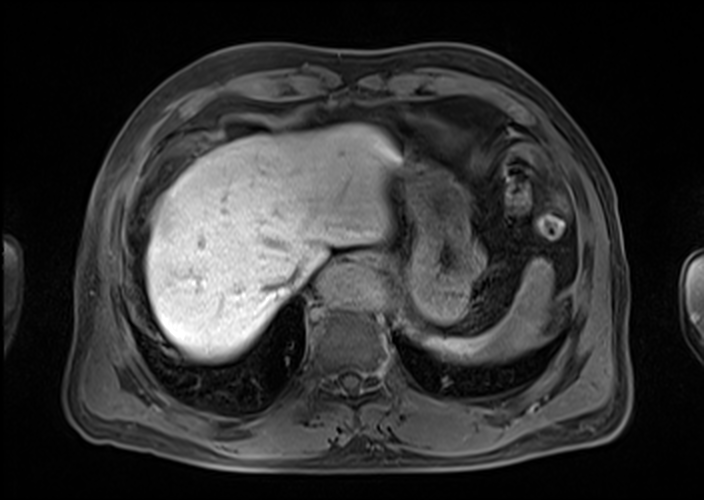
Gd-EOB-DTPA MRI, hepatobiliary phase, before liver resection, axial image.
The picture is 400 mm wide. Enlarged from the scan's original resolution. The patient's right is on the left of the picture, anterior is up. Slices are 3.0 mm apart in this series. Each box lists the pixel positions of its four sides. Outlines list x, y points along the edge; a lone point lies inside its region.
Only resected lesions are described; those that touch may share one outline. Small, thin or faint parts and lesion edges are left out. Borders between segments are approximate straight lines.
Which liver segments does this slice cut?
Couinaud segments I, II, IV, VII and VIII.
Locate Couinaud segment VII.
Outline (270, 288) (281, 292) (277, 307) (241, 347) (227, 355) (200, 357) (188, 351) (170, 337) (154, 309).
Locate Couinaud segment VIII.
Outline (160, 206) (293, 250) (297, 260) (295, 267) (277, 287) (154, 307) (148, 287) (148, 248).
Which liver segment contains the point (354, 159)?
Couinaud segment II.
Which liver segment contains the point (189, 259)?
Couinaud segment VIII.